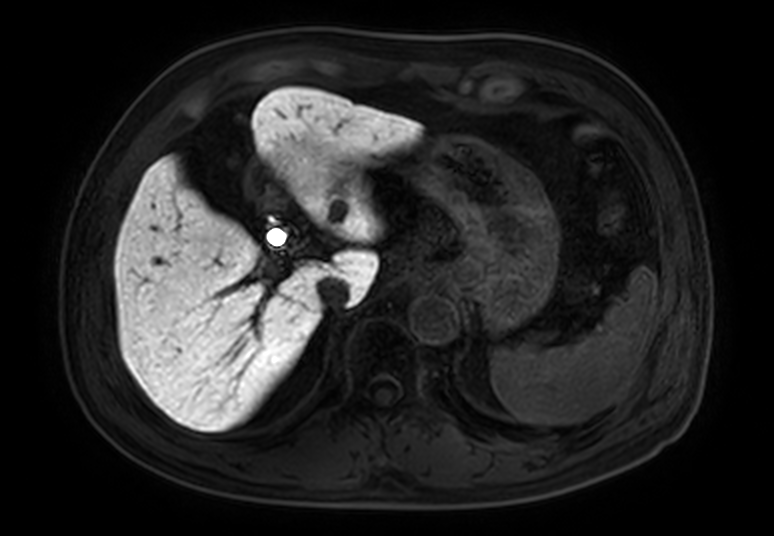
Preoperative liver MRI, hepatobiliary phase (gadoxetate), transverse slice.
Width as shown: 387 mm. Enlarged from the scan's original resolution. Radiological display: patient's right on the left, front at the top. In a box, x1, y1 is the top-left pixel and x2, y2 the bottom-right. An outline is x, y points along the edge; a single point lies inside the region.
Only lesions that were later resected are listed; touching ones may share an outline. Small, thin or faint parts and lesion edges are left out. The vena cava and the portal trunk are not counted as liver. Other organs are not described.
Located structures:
- Liver: outline 176,154 183,177 255,240 257,257 246,282 275,292 308,264 333,262 346,252 369,252 379,262 375,281 357,301 350,301 341,279 317,284 321,311 303,347 265,380 243,415 221,429 200,429 162,411 126,369 120,341 118,242 140,184 and outline 278,86 301,86 341,98 358,108 397,114 417,122 417,137 414,131 395,149 359,161 341,162 341,173 353,184 367,216 367,233 359,237 334,237 320,229 314,221 316,216 306,211 286,183 286,172 264,159 256,134 250,129 250,110 256,98
- Spleen: outline 642,268 651,272 653,280 651,327 639,359 613,399 571,423 528,423 508,411 490,383 494,354 575,348 600,333 608,310 624,299 626,286
No lesion that was later resected is cut by this slice.